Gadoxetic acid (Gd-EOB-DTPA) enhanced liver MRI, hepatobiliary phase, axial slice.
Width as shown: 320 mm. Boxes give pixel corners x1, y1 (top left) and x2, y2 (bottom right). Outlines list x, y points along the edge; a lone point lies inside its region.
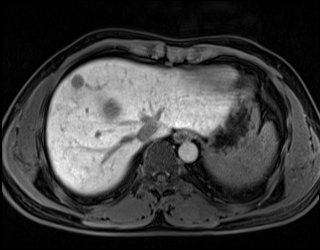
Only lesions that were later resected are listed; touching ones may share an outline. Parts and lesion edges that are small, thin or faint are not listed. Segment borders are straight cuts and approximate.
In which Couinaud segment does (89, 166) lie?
Segment VII.
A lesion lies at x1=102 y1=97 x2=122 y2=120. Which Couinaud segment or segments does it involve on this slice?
Segment VIII.
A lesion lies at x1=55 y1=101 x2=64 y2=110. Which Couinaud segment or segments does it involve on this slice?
Segment VIII.
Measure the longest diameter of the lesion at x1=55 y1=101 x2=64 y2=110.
About 11 mm.
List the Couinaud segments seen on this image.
Segments I, II, IV, VII and VIII.
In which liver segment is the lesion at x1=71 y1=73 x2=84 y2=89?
Segment VIII.
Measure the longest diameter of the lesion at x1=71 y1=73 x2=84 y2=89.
About 17 mm.
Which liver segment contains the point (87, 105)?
Segment VIII.